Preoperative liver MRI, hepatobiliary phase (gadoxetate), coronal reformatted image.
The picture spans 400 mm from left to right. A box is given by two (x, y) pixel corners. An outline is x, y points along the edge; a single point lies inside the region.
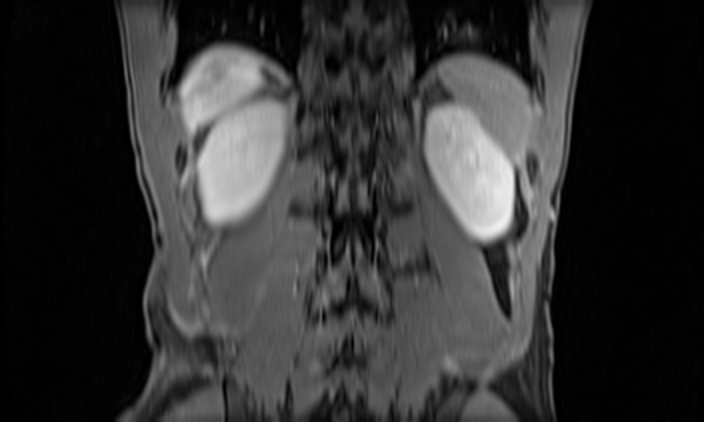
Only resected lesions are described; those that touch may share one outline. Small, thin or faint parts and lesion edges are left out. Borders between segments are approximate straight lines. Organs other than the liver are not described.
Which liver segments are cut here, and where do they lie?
Segment VII (right posterior section, superior): (182, 42)-(261, 126).